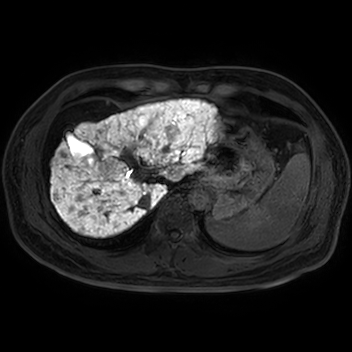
Gadoxetic acid (Gd-EOB-DTPA) enhanced liver MRI, hepatobiliary phase, transverse slice.
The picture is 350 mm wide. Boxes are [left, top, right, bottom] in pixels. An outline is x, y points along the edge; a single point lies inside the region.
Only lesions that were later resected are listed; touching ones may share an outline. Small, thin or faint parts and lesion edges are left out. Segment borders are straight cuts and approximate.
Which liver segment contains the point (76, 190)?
Segment VIII.
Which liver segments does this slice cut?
Segments I, III, IV, VII and VIII.
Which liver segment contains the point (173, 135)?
Segment III.
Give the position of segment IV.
Outline 113,115 116,116 128,145 127,147 123,148 119,155 119,159 125,165 123,178 97,167 96,166 101,158 100,148 96,144 95,146 83,140 73,131 83,123 97,123.